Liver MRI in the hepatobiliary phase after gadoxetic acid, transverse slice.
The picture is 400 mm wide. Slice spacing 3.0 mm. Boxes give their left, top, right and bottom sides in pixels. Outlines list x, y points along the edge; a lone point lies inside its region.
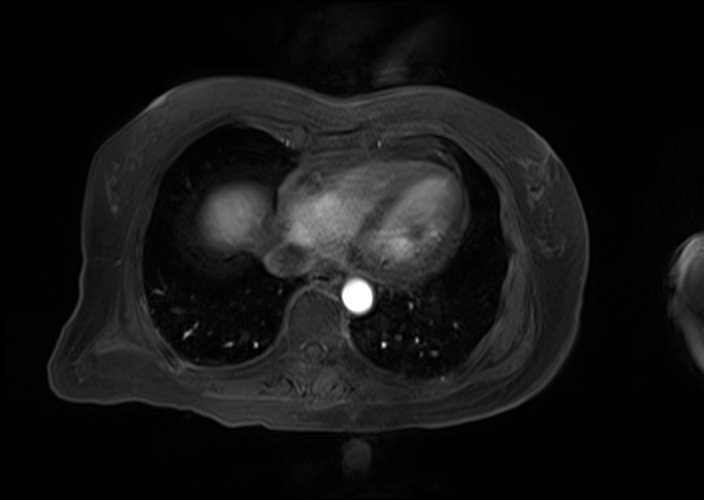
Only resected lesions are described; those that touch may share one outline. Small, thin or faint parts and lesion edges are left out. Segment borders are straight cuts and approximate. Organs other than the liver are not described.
Segment IV (left medial section) is seen at (243, 205). Segment VIII (right anterior section, superior) is seen at (221, 228).
No resected lesion lies on this slice.